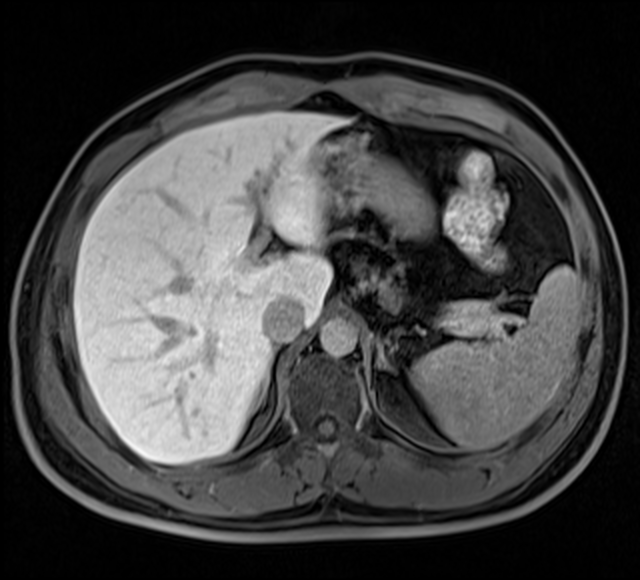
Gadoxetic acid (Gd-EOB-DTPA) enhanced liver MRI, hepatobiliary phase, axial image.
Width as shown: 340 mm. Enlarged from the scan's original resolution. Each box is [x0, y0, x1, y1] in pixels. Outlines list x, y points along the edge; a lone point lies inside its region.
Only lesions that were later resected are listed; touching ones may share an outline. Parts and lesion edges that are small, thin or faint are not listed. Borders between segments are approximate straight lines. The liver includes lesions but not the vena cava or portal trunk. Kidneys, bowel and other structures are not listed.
Liver: [74, 112, 345, 463]. The spleen is seen at outline 560,268 567,268 579,282 579,319 571,353 551,397 531,419 495,445 470,447 450,437 422,395 416,379 418,364 446,344 473,350 517,336 528,321 540,284. Hepatic lesion: [298, 148, 325, 177], lying in segment III, partly also segment II, longest diameter 17 mm here.